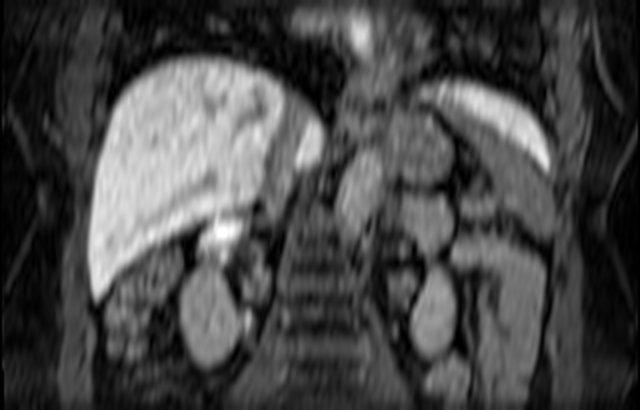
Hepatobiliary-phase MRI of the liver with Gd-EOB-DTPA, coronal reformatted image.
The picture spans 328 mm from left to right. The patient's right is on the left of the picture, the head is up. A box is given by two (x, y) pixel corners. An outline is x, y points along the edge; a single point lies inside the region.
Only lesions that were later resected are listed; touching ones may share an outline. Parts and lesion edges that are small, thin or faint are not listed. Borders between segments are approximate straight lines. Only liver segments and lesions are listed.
S1: outline (309, 116) (319, 117) (321, 135) (325, 141) (321, 162) (315, 165) (310, 177) (303, 177) (302, 172) (296, 169) (292, 158) (296, 155) (296, 145) (300, 141) (302, 124) (308, 121). S2 lies at outline (427, 89) (488, 89) (491, 96) (518, 96) (529, 114) (539, 117) (547, 138) (547, 156) (533, 157) (530, 149) (521, 149) (518, 142) (501, 136) (480, 115) (463, 115) (460, 108) (447, 108) (442, 95) (427, 95). S5 is seen at outline (99, 157) (218, 157) (219, 169) (199, 170) (197, 189) (185, 192) (185, 217) (195, 223) (161, 225) (159, 244) (149, 245) (128, 265) (121, 265) (109, 292) (93, 300) (88, 233). S6: outline (221, 157) (269, 158) (259, 196) (253, 199) (250, 211) (217, 211) (214, 218) (187, 218) (186, 192) (198, 189) (199, 171) (218, 171). S7 occupies outline (217, 61) (268, 68) (287, 90) (283, 121) (269, 138) (275, 145) (270, 157) (234, 156) (234, 138) (246, 128) (234, 117) (246, 116) (252, 104) (239, 102) (234, 90) (224, 87) (226, 74) (212, 73). S8 lies at outline (173, 55) (237, 56) (217, 60) (211, 69) (227, 76) (223, 87) (239, 103) (251, 104) (246, 115) (233, 117) (245, 124) (233, 138) (233, 156) (100, 156) (112, 104) (130, 76).
No lesion that was later resected is cut by this slice.